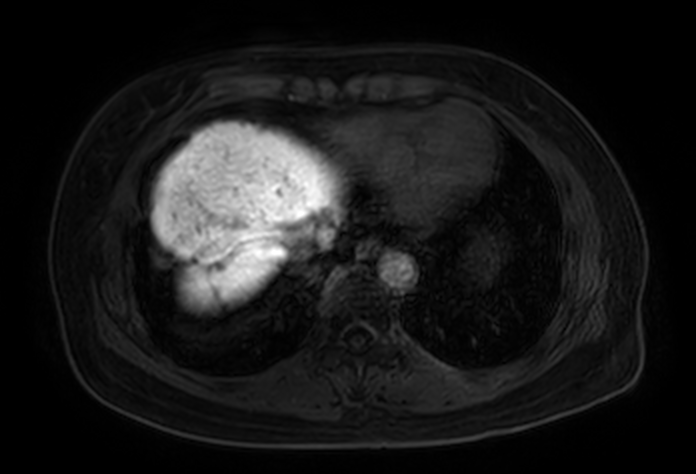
Liver MRI in the hepatobiliary phase after gadoxetic acid, axial slice.
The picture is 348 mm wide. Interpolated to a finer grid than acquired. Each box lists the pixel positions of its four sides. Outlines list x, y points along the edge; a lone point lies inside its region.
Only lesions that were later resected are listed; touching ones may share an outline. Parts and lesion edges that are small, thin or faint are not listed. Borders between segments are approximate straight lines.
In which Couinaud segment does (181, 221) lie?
Segment VIII (right anterior section, superior).
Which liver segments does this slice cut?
Segments II, IV, VII and VIII.
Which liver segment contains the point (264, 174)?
Segment IV (left medial section).
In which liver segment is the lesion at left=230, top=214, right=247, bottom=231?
Segment VIII.
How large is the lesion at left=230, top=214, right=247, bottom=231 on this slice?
About 9 mm.
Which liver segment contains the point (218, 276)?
Segment VII (right posterior section, superior).